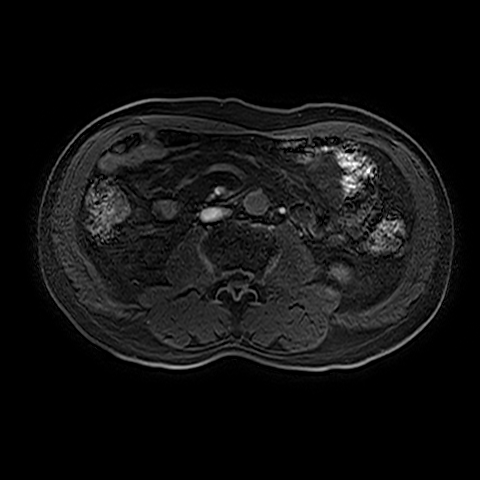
Hepatobiliary-phase MRI of the liver with Gd-EOB-DTPA, axial slice.
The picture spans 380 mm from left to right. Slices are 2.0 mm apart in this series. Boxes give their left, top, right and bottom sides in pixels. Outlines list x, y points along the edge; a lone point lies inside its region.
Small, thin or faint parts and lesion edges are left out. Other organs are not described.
{"right paraspinal muscle group": "outline (192, 291) (207, 296) (210, 300) (211, 297) (217, 298) (232, 315) (234, 325) (223, 336) (204, 343) (197, 344) (194, 336) (184, 347) (169, 344) (151, 328) (149, 317) (160, 306) (187, 296)", "left paraspinal muscle group": "outline (283, 295) (295, 300) (302, 298) (317, 313) (323, 315) (326, 321) (325, 331) (316, 345) (296, 352) (285, 352) (276, 350) (273, 343) (265, 346) (253, 341) (247, 335) (243, 328) (246, 311)"}